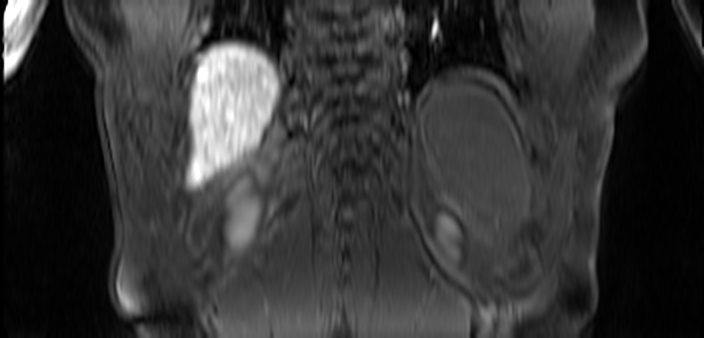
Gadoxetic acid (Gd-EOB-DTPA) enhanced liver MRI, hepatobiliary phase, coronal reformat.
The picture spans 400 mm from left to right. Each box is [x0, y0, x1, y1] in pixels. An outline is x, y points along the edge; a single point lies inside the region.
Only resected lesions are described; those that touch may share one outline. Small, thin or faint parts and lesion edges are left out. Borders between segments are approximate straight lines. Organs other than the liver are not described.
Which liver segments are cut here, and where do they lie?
S6 lies at (214, 147). S7 lies at (234, 88).